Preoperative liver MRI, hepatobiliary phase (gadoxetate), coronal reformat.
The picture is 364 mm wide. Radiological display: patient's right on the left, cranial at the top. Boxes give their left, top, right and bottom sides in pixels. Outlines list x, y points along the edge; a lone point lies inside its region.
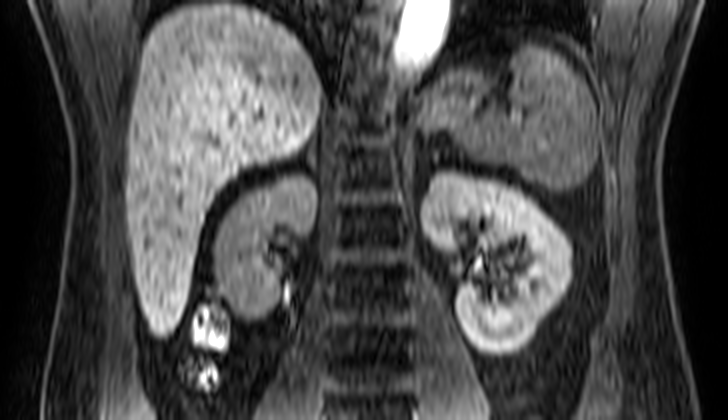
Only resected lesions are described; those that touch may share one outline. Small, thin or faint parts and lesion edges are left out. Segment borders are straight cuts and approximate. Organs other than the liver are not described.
Anatomy and findings:
- Couinaud segment VI: outline (132, 124) (313, 124) (294, 151) (270, 159) (255, 159) (239, 167) (213, 193) (197, 237) (187, 298) (175, 326) (166, 335) (157, 335) (152, 330) (136, 282) (126, 210)
- Couinaud segment VII: outline (196, 0) (229, 0) (231, 4) (256, 8) (295, 37) (311, 61) (319, 85) (314, 123) (132, 123) (142, 57) (156, 25) (177, 8)